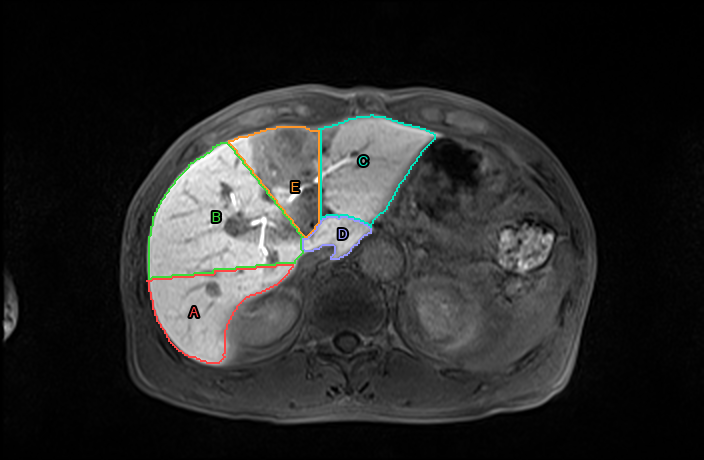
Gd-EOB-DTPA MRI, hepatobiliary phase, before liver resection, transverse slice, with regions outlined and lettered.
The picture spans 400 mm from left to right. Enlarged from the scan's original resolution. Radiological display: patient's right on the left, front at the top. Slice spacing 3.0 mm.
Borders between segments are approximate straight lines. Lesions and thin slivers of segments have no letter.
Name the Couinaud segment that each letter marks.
A: segment VII (right posterior section, superior)
B: segment VIII (right anterior section, superior)
C: segment II (left lateral section, superior)
D: segment I (caudate lobe)
E: segment IV (left medial section)